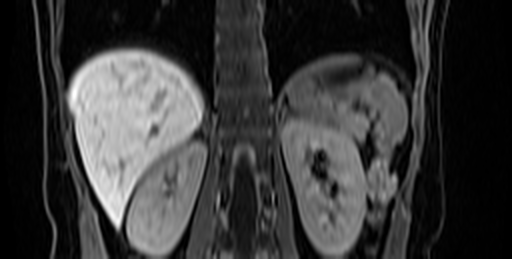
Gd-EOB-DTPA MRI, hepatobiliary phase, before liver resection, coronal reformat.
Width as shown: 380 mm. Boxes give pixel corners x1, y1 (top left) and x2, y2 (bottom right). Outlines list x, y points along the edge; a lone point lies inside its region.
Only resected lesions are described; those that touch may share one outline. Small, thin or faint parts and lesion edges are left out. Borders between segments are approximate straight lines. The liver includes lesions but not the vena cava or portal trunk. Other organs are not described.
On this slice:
- Liver: x1=70 y1=49 x2=201 y2=226
- Spleen: x1=288 y1=65 x2=407 y2=141 and x1=310 y1=53 x2=359 y2=72